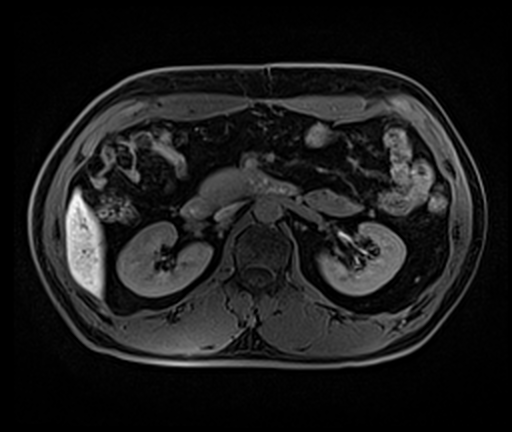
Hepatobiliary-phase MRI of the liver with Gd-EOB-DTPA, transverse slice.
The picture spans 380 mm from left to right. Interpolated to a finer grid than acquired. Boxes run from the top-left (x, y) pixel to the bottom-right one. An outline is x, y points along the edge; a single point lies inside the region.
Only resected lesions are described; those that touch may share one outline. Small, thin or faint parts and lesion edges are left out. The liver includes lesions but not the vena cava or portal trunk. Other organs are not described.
Liver: (66, 194) to (103, 295). The paraspinal muscle group lies at (126, 290) to (241, 349) and (226, 294) to (251, 319) and (260, 286) to (383, 353).
No resected lesion lies on this slice.